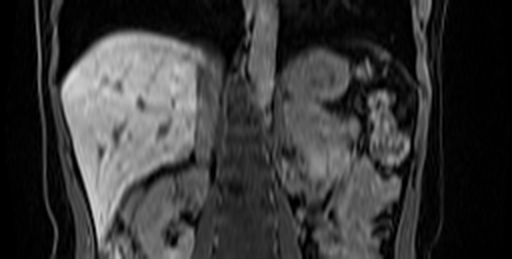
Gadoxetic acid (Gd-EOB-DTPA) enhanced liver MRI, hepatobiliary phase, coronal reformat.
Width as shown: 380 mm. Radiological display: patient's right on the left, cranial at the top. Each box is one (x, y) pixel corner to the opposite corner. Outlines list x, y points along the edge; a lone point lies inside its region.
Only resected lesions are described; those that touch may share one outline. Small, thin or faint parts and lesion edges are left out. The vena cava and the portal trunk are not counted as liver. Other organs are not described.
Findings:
- Liver: outline 113,32 156,32 158,36 168,36 170,40 178,40 181,45 195,49 197,99 193,132 187,144 142,177 135,177 121,191 103,233 99,234 76,156 72,130 64,112 62,90 70,69 80,57
This slice passes through no resected lesion.